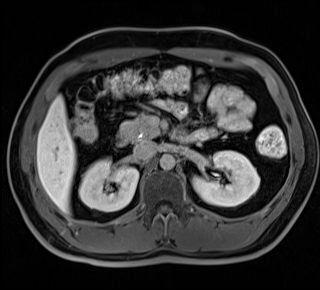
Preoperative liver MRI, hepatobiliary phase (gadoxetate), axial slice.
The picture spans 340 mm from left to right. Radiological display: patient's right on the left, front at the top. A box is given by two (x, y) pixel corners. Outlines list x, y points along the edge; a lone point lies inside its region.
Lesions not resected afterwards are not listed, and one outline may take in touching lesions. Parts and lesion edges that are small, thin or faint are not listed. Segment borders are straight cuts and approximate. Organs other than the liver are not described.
Segment 5 lies at outline (58, 96) (61, 97) (63, 102) (66, 129) (73, 150) (37, 150) (39, 132) (52, 103). Segment 6: outline (37, 151) (73, 151) (74, 162) (68, 189) (67, 211) (63, 211) (45, 189) (39, 174).
No resected lesion lies on this slice.